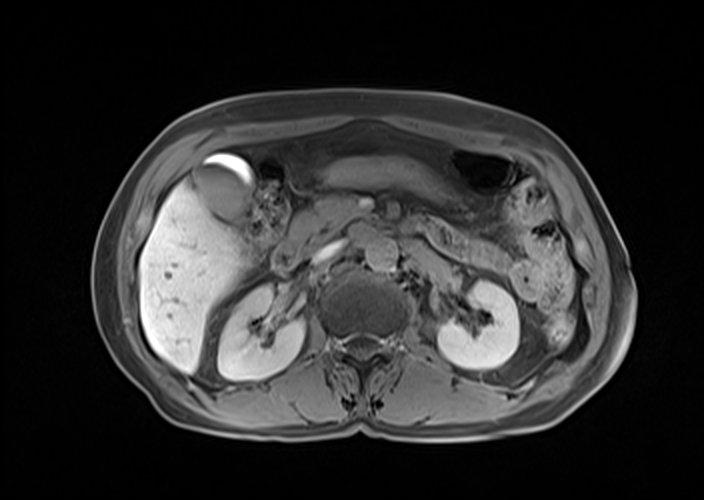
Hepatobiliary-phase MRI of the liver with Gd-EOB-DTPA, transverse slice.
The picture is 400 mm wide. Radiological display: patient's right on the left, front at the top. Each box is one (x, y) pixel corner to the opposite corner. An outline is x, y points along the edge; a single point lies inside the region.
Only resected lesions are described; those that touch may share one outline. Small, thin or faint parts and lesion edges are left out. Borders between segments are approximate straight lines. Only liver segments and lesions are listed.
{"segment V": "(190, 260)", "segment VI": "(179, 340)"}